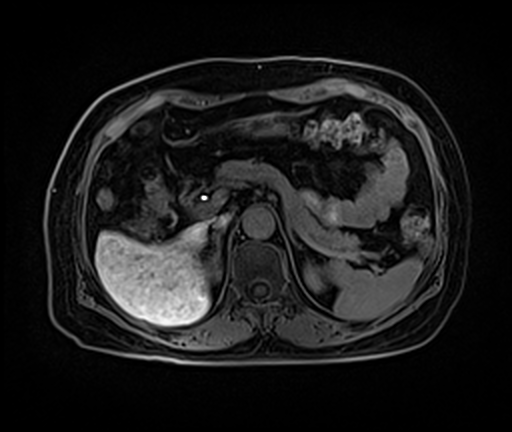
Gd-EOB-DTPA MRI, hepatobiliary phase, before liver resection, axial slice.
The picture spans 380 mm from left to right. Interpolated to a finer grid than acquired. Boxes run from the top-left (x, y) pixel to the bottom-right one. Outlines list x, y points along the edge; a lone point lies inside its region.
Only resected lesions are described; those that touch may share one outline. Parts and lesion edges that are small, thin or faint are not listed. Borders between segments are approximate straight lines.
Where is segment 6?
Outline 194,252 193,257 203,276 203,287 207,296 207,309 195,321 179,325 162,325 143,317 136,317 128,313 102,283 102,278.
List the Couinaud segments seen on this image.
Segments 5 and 6.
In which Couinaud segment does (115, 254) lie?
Segment 5.